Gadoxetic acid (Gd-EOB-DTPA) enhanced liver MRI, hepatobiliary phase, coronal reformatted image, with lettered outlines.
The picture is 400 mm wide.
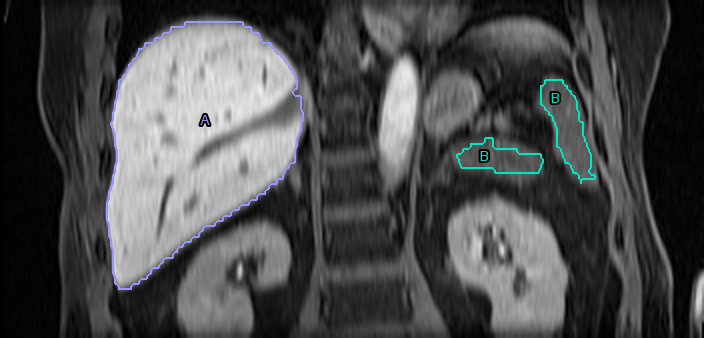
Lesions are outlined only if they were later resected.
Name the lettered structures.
A: liver
B: spleen